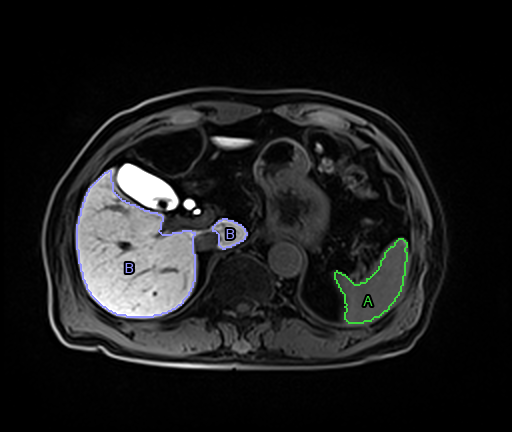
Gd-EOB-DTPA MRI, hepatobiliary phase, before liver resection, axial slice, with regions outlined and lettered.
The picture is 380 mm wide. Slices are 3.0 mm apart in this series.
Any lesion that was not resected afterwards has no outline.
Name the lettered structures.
A: spleen
B: liver